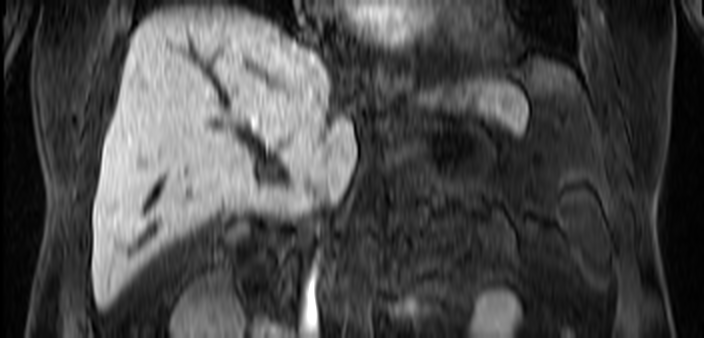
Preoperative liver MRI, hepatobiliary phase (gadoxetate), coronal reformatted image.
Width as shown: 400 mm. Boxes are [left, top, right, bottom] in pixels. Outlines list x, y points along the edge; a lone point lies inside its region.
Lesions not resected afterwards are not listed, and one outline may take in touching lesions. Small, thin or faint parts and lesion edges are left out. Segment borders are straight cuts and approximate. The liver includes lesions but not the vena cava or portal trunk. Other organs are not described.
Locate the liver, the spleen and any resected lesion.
Liver: box [90, 5, 357, 311] and outline 479,79 490,79 493,85 509,85 511,90 521,91 527,120 520,136 515,136 512,128 505,126 496,115 481,115 478,105 404,104 405,100 418,100 421,95 426,95 430,85 476,85. Spleen: [562, 190, 607, 263].
No resected lesion lies on this slice.